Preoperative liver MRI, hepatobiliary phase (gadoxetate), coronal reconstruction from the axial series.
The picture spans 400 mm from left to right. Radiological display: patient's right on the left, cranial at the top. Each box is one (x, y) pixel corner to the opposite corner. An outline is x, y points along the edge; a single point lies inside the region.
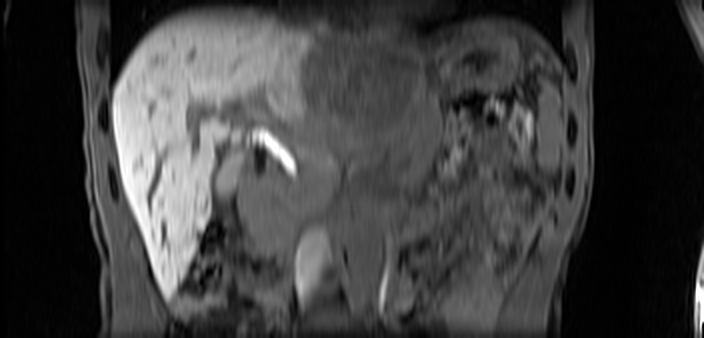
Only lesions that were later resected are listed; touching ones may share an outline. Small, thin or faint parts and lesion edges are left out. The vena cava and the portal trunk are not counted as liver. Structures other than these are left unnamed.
The liver lies at outline 191,5 265,11 274,26 293,37 303,32 406,37 419,48 427,83 419,109 411,112 415,120 393,122 398,131 335,131 310,120 298,126 288,120 241,120 243,135 225,136 213,154 211,215 168,304 122,188 112,101 134,48 159,21. Spleen: (540, 90) to (561, 168). Focal liver lesion: (300, 37) to (423, 131), longest diameter 73 mm here, darker than the surrounding parenchyma.